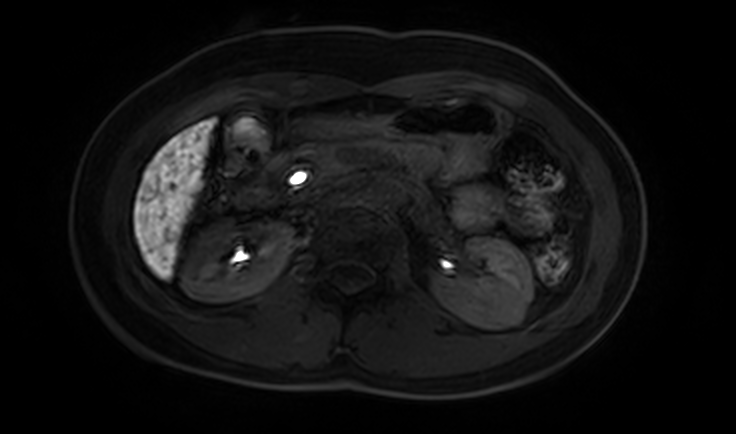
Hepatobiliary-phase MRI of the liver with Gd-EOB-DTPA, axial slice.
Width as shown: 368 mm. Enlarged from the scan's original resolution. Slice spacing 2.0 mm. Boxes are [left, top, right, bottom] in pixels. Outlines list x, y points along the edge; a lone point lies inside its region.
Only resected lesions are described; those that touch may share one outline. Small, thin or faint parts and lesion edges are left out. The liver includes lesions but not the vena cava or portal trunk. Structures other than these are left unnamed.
Liver: outline 210,120 217,121 207,134 203,177 191,201 181,210 171,269 164,281 154,275 134,241 134,202 158,148 186,128. The right back muscle group (paraspinal) lies at [192, 282, 339, 365]. The left back muscle group (paraspinal) occupies [348, 298, 501, 371].
No resected lesion lies on this slice.